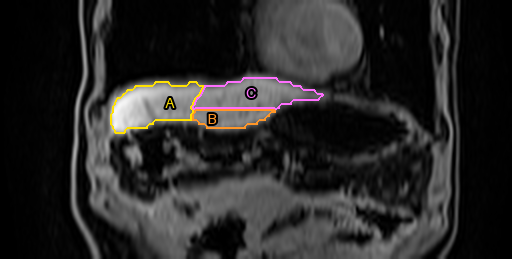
Preoperative liver MRI, hepatobiliary phase (gadoxetate), coronal reformat, with regions outlined and lettered.
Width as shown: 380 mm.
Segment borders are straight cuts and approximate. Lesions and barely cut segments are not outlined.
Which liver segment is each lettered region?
A: S4
B: S3
C: S2